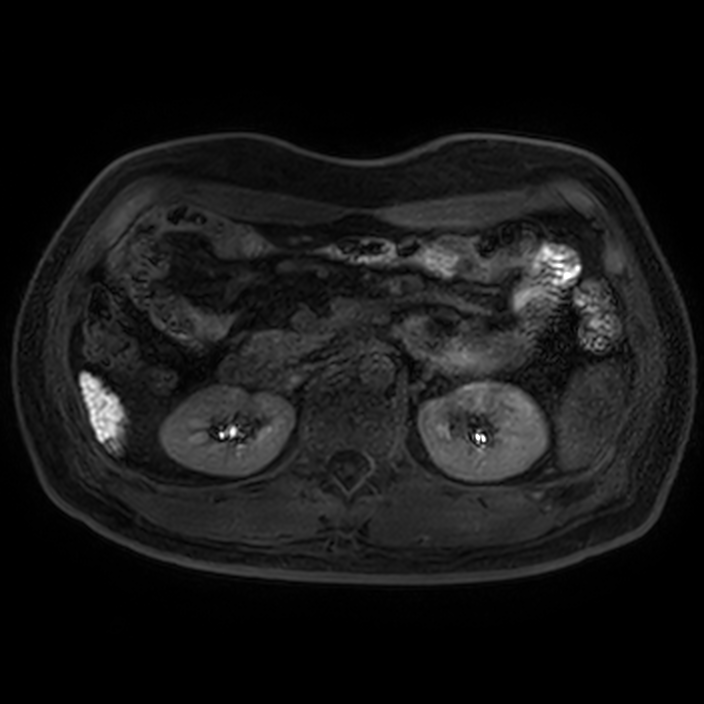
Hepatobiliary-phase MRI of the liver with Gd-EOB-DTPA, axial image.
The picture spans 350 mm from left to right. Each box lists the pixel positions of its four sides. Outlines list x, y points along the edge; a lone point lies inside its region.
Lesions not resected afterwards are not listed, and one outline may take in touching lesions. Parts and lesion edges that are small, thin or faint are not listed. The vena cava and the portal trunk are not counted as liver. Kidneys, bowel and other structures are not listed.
{"liver": "left=80, top=372, right=127, bottom=443", "spleen": "left=560, top=372, right=613, bottom=467", "right paraspinal muscle group": "left=148, top=478, right=341, bottom=539", "left paraspinal muscle group": "left=352, top=488, right=545, bottom=545"}
No resected lesion lies on this slice.